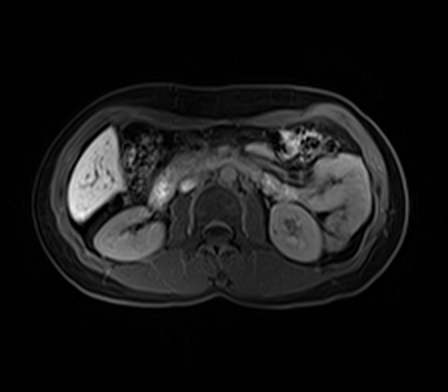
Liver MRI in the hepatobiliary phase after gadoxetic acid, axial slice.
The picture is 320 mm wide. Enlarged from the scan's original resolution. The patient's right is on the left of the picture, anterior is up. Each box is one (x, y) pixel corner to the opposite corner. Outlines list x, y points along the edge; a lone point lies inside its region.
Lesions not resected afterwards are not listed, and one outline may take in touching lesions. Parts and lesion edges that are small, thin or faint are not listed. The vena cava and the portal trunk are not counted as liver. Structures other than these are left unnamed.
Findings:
- Liver: outline 108,128 113,130 117,142 117,169 121,185 89,215 76,219 68,203 72,174 88,146
- Right paraspinal musculature: outline 172,250 181,250 188,260 192,256 205,256 211,260 213,277 207,276 211,285 205,291 191,295 166,295 144,291 114,277 116,268 149,264 154,258
- Left paraspinal musculature: outline 254,250 267,250 292,266 319,270 319,273 309,283 281,293 250,293 236,289 234,280 226,275 224,262 232,254 241,254 247,262 250,252